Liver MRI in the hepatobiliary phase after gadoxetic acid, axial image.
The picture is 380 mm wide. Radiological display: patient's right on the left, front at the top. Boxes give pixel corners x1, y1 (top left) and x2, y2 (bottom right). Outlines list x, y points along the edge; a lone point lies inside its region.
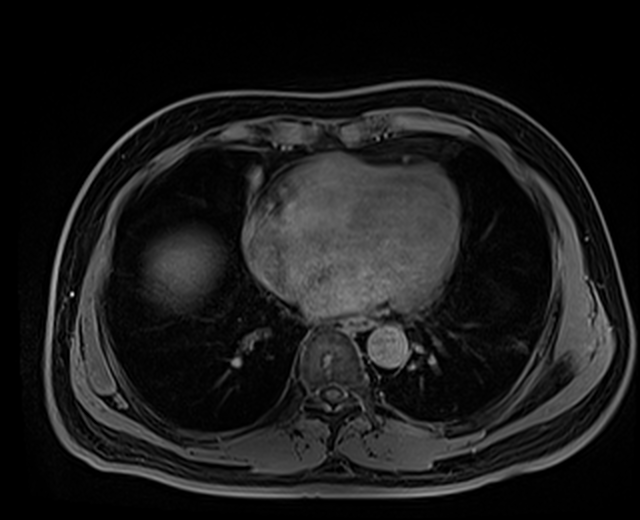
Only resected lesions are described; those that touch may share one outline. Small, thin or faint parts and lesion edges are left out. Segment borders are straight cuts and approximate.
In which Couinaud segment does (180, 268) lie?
Couinaud segment VIII.
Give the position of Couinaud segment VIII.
Outline 170,242 199,246 209,258 207,279 191,293 170,295 156,281 152,269 154,254.
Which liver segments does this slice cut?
Couinaud segment VIII.